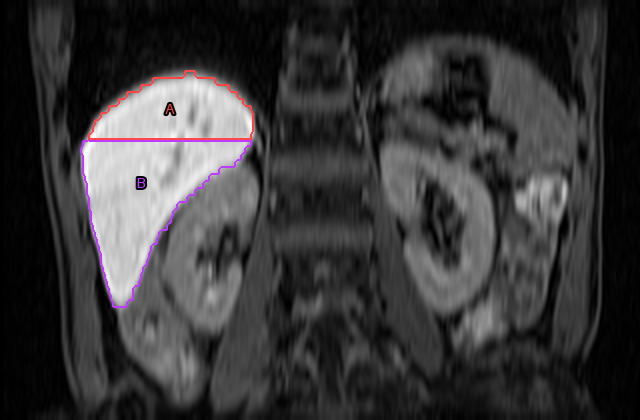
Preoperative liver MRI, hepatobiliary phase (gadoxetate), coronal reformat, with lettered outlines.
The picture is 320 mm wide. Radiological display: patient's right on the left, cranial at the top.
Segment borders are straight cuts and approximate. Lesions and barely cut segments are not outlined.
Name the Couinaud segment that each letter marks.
A: segment 7
B: segment 6